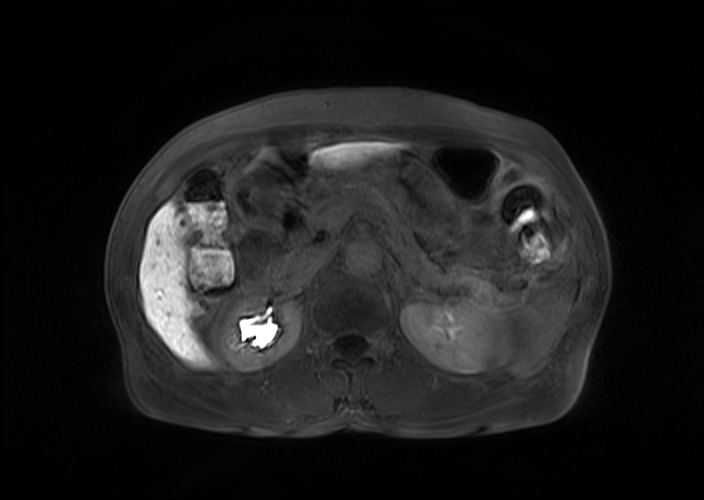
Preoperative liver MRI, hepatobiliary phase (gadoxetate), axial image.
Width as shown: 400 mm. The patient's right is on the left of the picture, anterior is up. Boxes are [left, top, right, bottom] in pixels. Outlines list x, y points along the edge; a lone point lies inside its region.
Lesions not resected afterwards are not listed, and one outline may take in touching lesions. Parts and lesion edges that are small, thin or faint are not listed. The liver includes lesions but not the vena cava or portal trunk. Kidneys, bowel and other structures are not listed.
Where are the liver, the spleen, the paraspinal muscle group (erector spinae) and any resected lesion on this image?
The liver is seen at outline 168,200 173,200 175,231 183,250 183,289 191,306 189,327 207,356 209,367 196,367 172,351 144,315 140,260 146,249 150,222 and box [310, 142, 403, 167]. The spleen is seen at [520, 290, 565, 349]. The right paraspinal muscle group (erector spinae) lies at (315, 394). The left paraspinal muscle group (erector spinae) is seen at (404, 391).